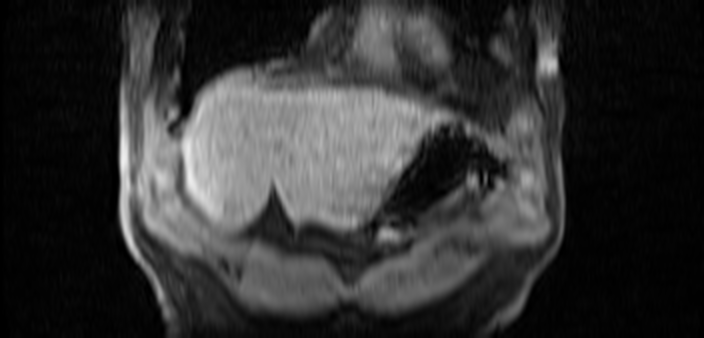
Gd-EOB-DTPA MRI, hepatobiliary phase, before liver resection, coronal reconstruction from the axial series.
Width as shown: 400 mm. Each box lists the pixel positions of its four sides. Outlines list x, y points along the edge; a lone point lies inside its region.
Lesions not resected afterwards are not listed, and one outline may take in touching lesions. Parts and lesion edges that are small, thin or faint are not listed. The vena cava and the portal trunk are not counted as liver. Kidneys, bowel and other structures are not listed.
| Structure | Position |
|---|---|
| liver | outline (223, 74) (250, 74) (255, 85) (267, 90) (324, 90) (326, 85) (382, 90) (431, 111) (446, 111) (447, 120) (415, 138) (399, 178) (387, 180) (373, 215) (364, 216) (354, 231) (333, 231) (322, 221) (295, 226) (274, 184) (248, 226) (213, 226) (186, 183) (184, 133) (198, 96) |
No lesion that was later resected is cut by this slice.